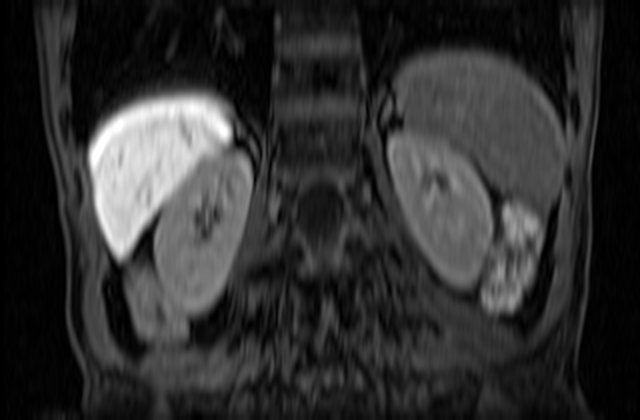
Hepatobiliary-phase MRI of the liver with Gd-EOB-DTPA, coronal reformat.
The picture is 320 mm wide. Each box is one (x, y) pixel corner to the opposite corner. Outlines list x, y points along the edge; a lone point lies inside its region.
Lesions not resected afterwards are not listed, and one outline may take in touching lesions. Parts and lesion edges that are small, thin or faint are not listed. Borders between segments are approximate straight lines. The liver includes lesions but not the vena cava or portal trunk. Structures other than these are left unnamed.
Liver: (86, 92) to (231, 258). The spleen lies at (400, 49) to (559, 202).
No lesion that was later resected is cut by this slice.